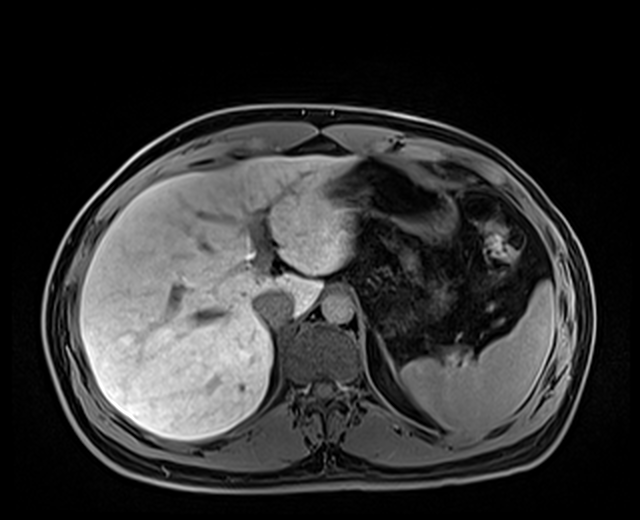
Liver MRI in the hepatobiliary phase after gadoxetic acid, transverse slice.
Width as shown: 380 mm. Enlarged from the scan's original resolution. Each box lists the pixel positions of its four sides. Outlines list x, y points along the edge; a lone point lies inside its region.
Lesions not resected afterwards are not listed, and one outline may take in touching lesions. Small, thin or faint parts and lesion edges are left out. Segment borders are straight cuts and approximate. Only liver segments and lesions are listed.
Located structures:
- S1: outline (282, 272) (295, 272) (323, 282) (317, 299) (299, 315) (294, 315) (294, 302) (285, 291) (262, 291) (260, 287) (264, 278)
- S2: outline (270, 156) (333, 156) (355, 160) (347, 171) (332, 177) (325, 186) (327, 199) (349, 214) (351, 230) (349, 253) (335, 271) (315, 277) (304, 275) (280, 257) (256, 161)
- S4: outline (244, 160) (257, 162) (265, 202) (265, 211) (257, 216) (249, 230) (253, 255) (247, 260) (247, 267) (224, 257) (138, 197) (162, 180) (190, 172) (221, 170)
- S7: outline (240, 310) (253, 310) (267, 332) (271, 342) (271, 365) (261, 401) (249, 415) (229, 429) (199, 439) (164, 437) (138, 425) (100, 389) (86, 353) (84, 334)
- S8: outline (134, 198) (143, 200) (170, 222) (259, 278) (261, 293) (255, 296) (251, 309) (82, 335) (80, 302) (88, 268) (104, 234)